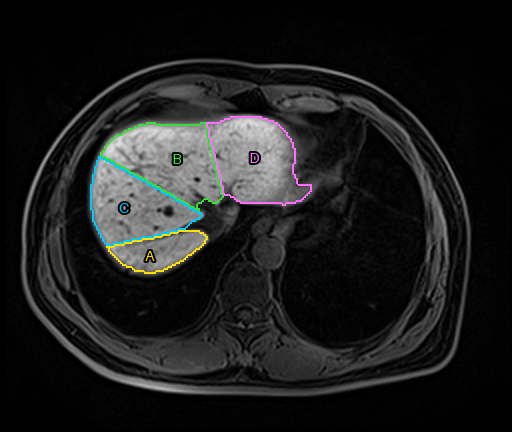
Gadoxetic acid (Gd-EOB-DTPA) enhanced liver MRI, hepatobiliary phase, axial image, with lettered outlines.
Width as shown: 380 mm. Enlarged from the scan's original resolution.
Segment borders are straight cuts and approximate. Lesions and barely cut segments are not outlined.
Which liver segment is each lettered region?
A: Couinaud segment VII
B: Couinaud segment IV
C: Couinaud segment VIII
D: Couinaud segment II